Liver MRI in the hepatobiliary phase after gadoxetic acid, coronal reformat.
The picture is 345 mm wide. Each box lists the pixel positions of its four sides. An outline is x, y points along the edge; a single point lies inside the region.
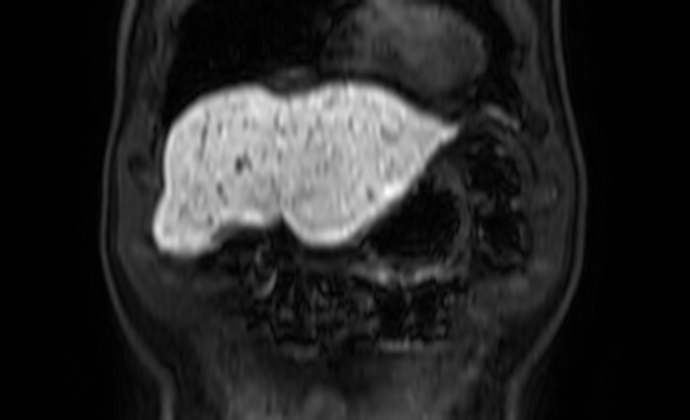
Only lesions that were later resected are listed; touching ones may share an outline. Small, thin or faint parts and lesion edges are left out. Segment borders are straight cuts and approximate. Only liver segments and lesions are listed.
Couinaud segment II lies at outline (335, 84) (382, 88) (415, 112) (446, 124) (451, 134) (446, 139) (302, 139) (322, 92). Couinaud segment III occupies outline (299, 140) (441, 142) (403, 194) (374, 219) (342, 239) (311, 243) (278, 215) (280, 185). Couinaud segment IV is seen at outline (235, 88) (262, 88) (283, 100) (308, 96) (311, 92) (321, 94) (301, 139) (291, 149) (277, 193) (277, 215) (266, 223) (231, 219) (221, 223) (206, 239) (176, 239) (172, 226) (172, 181) (166, 167) (170, 133) (195, 104). Couinaud segment V is seen at outline (166, 168) (171, 181) (171, 226) (175, 239) (163, 247) (154, 230) (154, 225) (158, 209) (166, 194).
This slice passes through no resected lesion.